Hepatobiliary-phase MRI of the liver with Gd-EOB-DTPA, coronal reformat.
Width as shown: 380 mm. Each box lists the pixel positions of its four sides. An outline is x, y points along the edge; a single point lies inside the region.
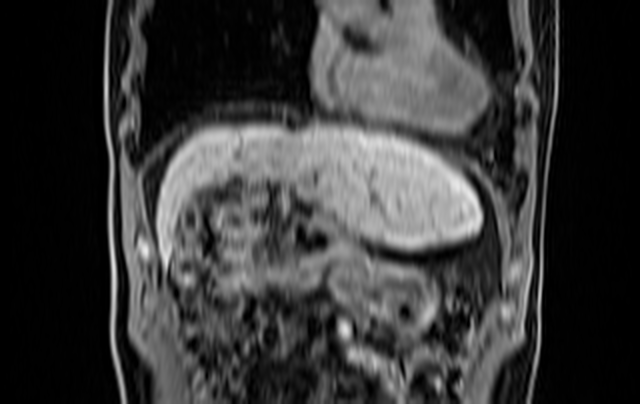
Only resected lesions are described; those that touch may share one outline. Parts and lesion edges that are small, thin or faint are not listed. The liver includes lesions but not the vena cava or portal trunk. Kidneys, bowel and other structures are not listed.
Liver: outline (313, 121) (343, 131) (406, 131) (418, 146) (463, 167) (485, 213) (479, 236) (465, 246) (392, 251) (384, 241) (341, 226) (336, 211) (295, 196) (286, 181) (232, 177) (216, 186) (199, 186) (179, 203) (163, 277) (156, 208) (168, 157) (178, 150) (178, 142) (195, 141) (199, 131) (213, 126) (284, 126) (295, 136).